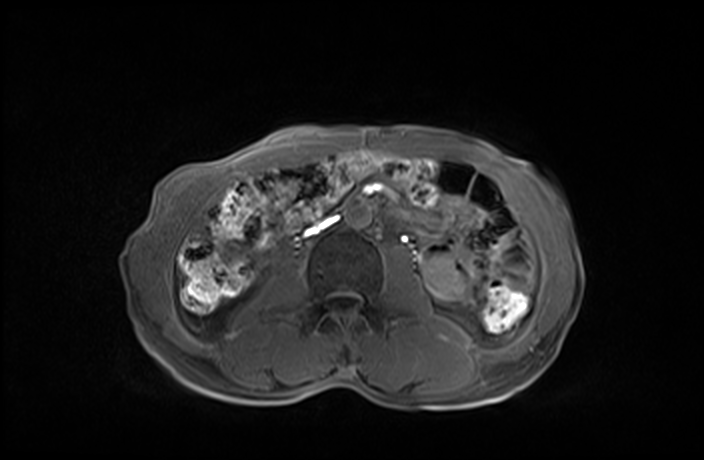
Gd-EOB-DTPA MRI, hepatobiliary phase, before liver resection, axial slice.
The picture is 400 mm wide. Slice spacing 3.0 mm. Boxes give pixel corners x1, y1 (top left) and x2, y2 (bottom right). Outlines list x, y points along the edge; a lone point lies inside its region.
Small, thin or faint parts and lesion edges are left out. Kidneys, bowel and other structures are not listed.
Located structures:
- Right paraspinal muscle group: (292, 359)
- Left paraspinal muscle group: x1=356 y1=326 x2=469 y2=389